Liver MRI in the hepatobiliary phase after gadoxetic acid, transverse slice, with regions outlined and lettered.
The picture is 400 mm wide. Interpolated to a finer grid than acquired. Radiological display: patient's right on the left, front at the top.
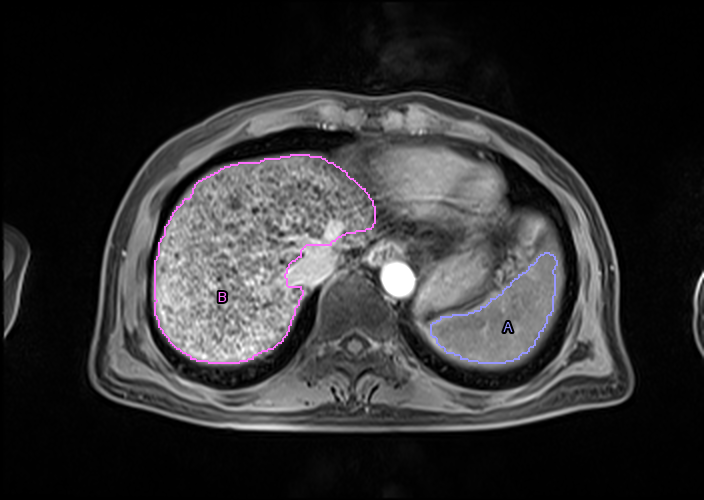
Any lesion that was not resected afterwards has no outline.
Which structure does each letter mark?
A: spleen
B: liver